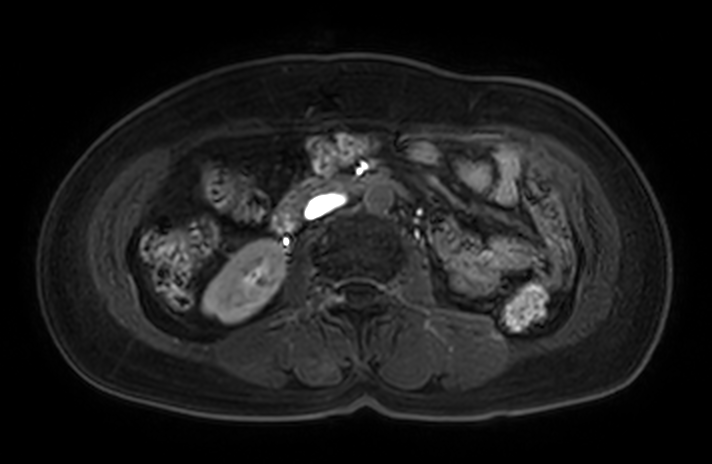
Liver MRI in the hepatobiliary phase after gadoxetic acid, axial image.
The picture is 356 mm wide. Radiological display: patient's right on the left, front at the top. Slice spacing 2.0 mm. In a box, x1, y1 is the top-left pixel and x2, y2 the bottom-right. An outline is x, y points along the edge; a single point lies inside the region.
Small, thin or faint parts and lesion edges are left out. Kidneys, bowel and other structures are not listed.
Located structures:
- Right paraspinal muscle group (erector spinae): x1=216 y1=326 x2=357 y2=387
- Left paraspinal muscle group (erector spinae): x1=378 y1=316 x2=509 y2=391